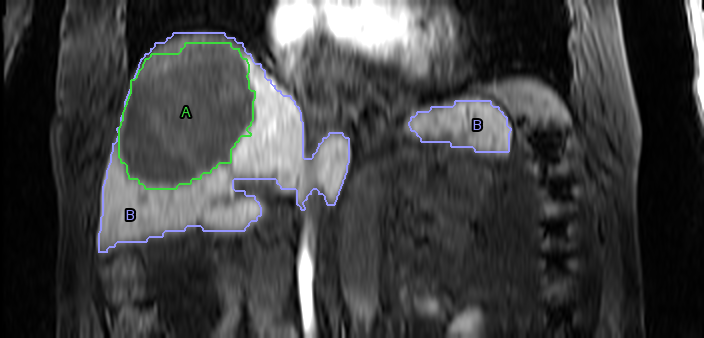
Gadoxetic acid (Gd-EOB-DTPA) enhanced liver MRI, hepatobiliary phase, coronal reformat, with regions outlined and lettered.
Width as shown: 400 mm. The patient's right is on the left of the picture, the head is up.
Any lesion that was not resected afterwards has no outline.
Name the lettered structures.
A: focal liver lesion (later resected)
B: liver